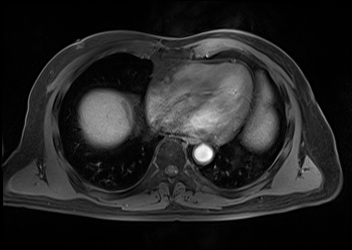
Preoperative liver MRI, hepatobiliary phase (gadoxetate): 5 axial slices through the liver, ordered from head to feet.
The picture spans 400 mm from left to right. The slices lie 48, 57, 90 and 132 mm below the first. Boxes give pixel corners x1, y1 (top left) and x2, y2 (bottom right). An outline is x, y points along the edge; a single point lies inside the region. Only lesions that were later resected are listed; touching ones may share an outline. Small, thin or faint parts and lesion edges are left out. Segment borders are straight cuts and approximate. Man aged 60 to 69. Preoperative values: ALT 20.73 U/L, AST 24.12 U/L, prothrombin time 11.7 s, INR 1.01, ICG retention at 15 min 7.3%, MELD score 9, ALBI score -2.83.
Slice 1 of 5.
Shows Couinaud segment VIII.
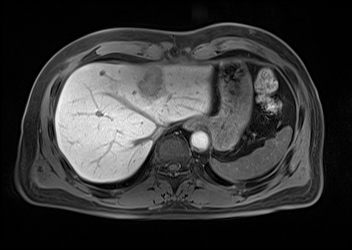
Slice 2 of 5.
Shows Couinaud segments II, IV, VII and VIII. Focal liver lesion at x1=138 y1=66 x2=162 y2=96, located in Couinaud segments II and IV, longest diameter 36 mm here, hypointense to the surrounding liver.
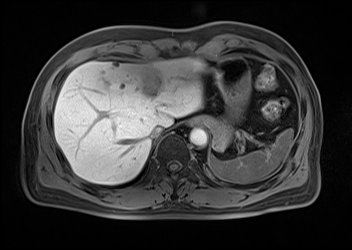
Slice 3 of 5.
Shows Couinaud segments I, II, IV, VII and VIII. Focal liver lesion at x1=141 y1=69 x2=160 y2=96, located in Couinaud segments II and IV, longest diameter 33 mm here, darker than the surrounding parenchyma.
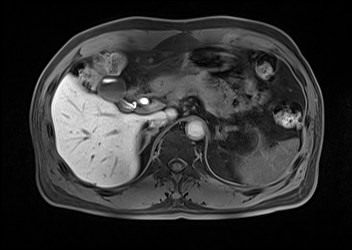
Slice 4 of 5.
Shows Couinaud segments I, V and VI.
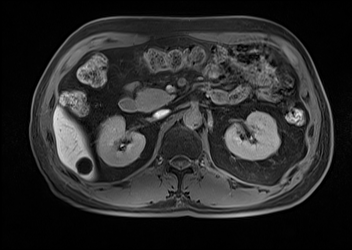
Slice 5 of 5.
Shows the liver.
Summary: focal liver lesion in Couinaud segment IV, extending into Couinaud segment II, up to 36 mm across; later resected. Histology of the resected specimen: intrahepatic cholangiocarcinoma.
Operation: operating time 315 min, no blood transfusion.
Outcome: no grade B/C post-hepatectomy liver failure.